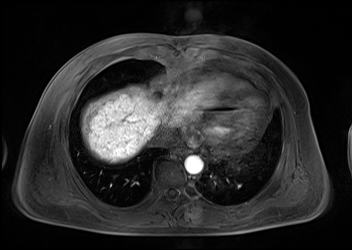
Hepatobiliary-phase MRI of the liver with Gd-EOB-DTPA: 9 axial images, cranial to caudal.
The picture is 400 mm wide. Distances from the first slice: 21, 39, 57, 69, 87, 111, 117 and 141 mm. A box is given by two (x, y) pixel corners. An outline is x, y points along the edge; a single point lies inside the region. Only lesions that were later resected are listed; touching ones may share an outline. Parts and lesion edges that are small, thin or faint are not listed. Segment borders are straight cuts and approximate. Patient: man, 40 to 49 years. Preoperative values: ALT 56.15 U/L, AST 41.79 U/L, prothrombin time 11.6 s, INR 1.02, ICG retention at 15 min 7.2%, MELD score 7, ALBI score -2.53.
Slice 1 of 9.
Seen here: Couinaud segments IV, VII and VIII.
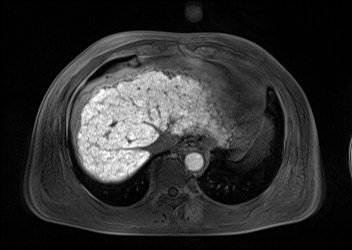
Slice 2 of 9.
Seen here: Couinaud segments II, IV, VII and VIII.
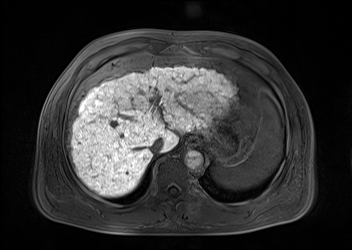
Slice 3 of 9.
Seen here: Couinaud segments I, II, IV, VII and VIII.
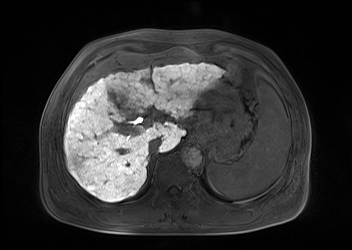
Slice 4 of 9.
Seen here: Couinaud segments I, III, IV, VII and VIII. Liver lesion at (71, 154)-(83, 168), located in Couinaud segment VII, 18 mm across on this slice, darker than the surrounding parenchyma.
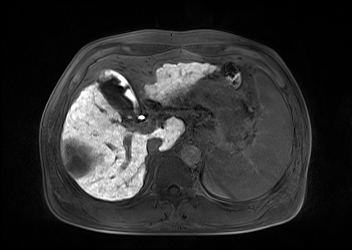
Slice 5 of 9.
Seen here: Couinaud segments I, III, IV, V and VI. Liver lesion at (63, 139)-(96, 177), in Couinaud segment VI, measuring 46 mm on this slice, darker than the surrounding parenchyma.
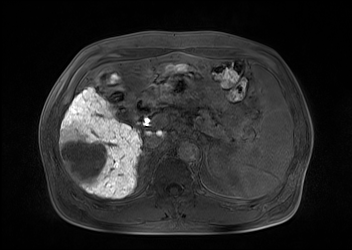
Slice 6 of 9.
Seen here: Couinaud segments III, V and VI. Liver lesion at (60, 139)-(106, 181), lying in Couinaud segment VI, extending into Couinaud segment V, longest diameter 54 mm here, darker than the surrounding parenchyma.
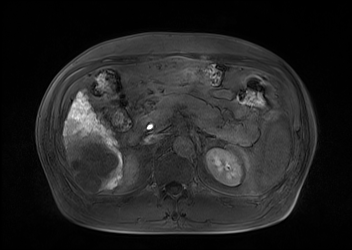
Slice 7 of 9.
Seen here: Couinaud segments V and VI. Liver lesion at (70, 141)-(119, 192), lying in Couinaud segment VI, longest diameter 61 mm here, hypointense to the surrounding liver.
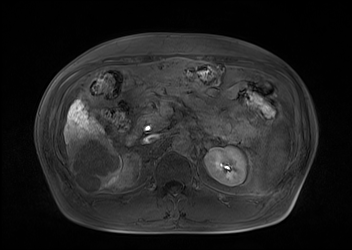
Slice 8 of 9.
Seen here: Couinaud segments V and VI. Liver lesion at (69, 137)-(120, 192), in Couinaud segment VI, longest diameter 64 mm here, hypointense to the surrounding liver.
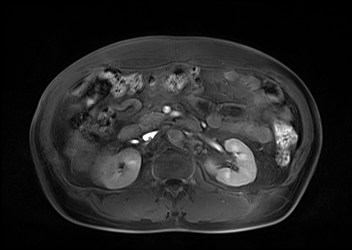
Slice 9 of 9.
Seen here: Couinaud segment VI. Liver lesion at (67, 133)-(97, 170), lying in Couinaud segment VI, 44 mm across on this slice.
Impression: liver lesion in Couinaud segment VI, up to 64 mm across; later resected. Pathology after resection: hepatocellular carcinoma. Pathology of the surrounding liver: fibrosis or cirrhosis.
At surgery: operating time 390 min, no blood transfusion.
Outcome: no grade B/C post-hepatectomy liver failure.